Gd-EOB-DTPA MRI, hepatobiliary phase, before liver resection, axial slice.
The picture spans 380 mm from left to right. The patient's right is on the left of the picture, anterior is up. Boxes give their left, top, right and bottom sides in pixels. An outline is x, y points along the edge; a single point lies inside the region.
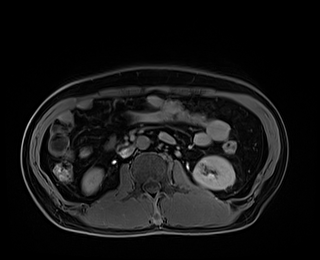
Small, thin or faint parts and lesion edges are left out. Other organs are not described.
{"right paraspinal muscle group (erector spinae)": "left=87, top=199, right=151, bottom=228", "left paraspinal muscle group (erector spinae)": "left=158, top=190, right=227, bottom=226"}